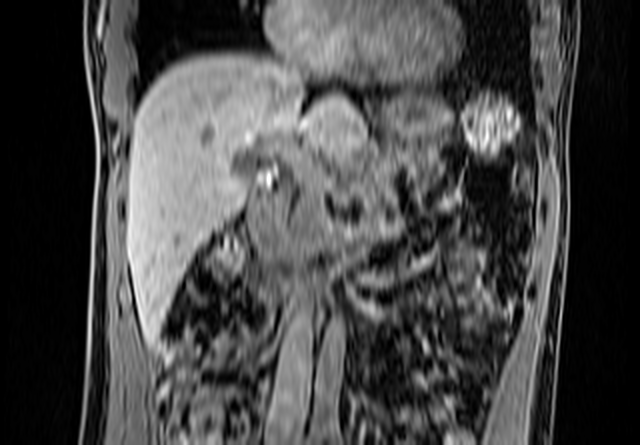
Preoperative liver MRI, hepatobiliary phase (gadoxetate), coronal reconstruction from the axial series.
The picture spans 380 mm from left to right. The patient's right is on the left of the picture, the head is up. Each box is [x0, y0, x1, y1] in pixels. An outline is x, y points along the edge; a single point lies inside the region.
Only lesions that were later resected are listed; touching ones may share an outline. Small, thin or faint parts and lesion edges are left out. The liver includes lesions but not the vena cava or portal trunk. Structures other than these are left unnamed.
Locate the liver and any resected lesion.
Liver: outline 200,51 249,51 296,71 307,92 301,116 331,86 344,86 367,140 344,161 329,161 296,130 233,151 237,175 249,183 245,205 187,259 159,337 147,343 126,246 132,122 160,72.
This slice passes through no resected lesion.